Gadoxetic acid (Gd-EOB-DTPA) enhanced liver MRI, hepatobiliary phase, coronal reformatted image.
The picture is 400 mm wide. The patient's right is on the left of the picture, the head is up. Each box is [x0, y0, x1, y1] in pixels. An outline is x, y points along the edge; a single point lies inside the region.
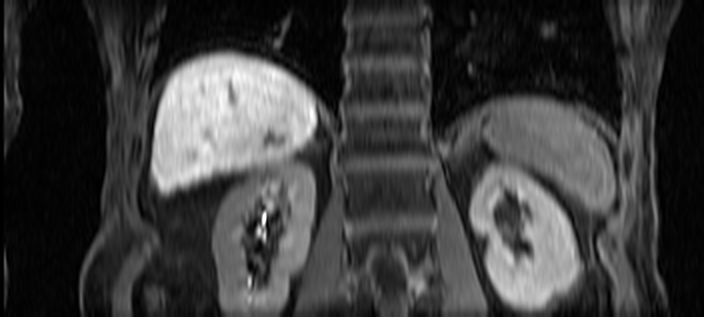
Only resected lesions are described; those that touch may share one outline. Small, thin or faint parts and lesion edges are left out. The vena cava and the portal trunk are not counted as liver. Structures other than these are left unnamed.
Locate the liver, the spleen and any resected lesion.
Liver: [152, 53, 315, 194]. The spleen occupies [484, 100, 613, 205].